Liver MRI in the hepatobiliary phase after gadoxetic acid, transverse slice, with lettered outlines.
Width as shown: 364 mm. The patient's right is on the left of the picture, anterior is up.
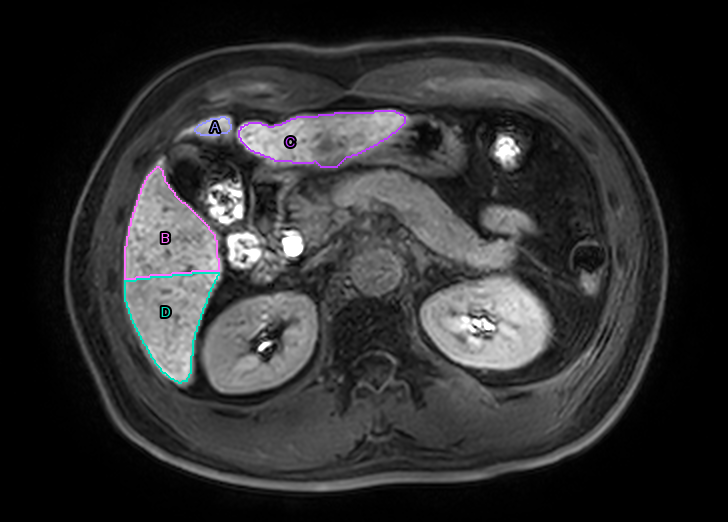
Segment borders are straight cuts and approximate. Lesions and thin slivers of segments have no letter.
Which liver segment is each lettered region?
A: Couinaud segment IV
B: Couinaud segment V
C: Couinaud segment III
D: Couinaud segment VI